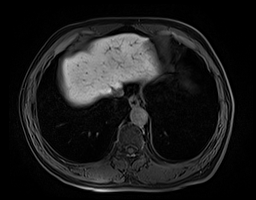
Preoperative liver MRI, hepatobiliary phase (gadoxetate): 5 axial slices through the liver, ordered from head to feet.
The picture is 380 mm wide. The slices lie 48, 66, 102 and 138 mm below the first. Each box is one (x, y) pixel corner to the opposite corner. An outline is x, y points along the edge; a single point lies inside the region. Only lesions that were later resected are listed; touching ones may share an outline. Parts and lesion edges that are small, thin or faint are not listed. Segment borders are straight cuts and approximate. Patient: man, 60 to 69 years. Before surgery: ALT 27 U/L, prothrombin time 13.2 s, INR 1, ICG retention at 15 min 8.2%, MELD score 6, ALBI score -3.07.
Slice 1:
Shows segments 2, 4 and 8.
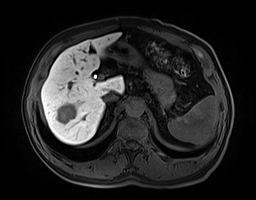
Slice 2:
Shows segments 1, 3, 4, 7 and 8. Focal liver lesion at (56, 103) to (77, 124), lying in segment 7, longest diameter 35 mm here, darker than the surrounding parenchyma.
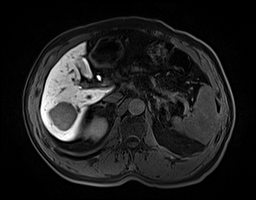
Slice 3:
Shows segments 4, 5 and 6. Focal liver lesion at (49, 102) to (76, 131), lying in segment 6, measuring 46 mm on this slice, darker than the surrounding parenchyma.
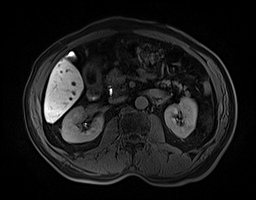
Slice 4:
Shows segments 5 and 6.
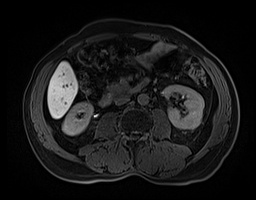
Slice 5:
Shows segments 5 and 6.
Overall: focal liver lesion in segment 6, up to 46 mm across; later resected. Pathology result on record: hepatocellular carcinoma. Non-tumoral liver on pathology: hepatitis.
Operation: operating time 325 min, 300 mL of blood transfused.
No post-hepatectomy liver failure of grade B or C was recorded.